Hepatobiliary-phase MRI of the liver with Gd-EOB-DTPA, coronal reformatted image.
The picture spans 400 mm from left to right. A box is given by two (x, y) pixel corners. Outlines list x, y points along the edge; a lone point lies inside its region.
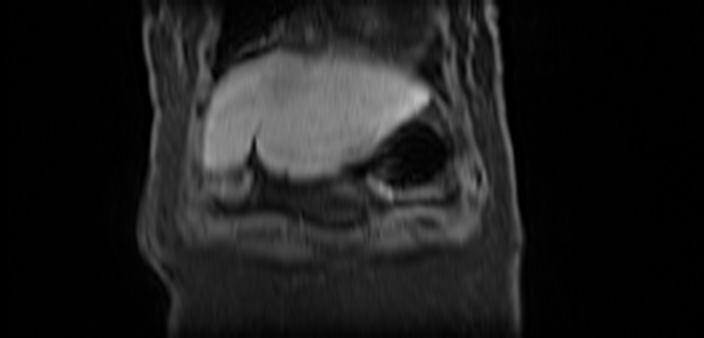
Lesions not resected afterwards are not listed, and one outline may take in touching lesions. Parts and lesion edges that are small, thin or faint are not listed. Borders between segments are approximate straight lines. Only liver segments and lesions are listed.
Segment 2: (284, 58)-(429, 105). Segment 3 lies at (256, 105)-(423, 179). Segment 4: outline (273, 53) (292, 53) (301, 64) (283, 104) (271, 120) (249, 138) (251, 146) (240, 163) (207, 168) (202, 151) (204, 117) (214, 98) (214, 85) (231, 69) (244, 69) (247, 63) (258, 63). The lesion occupies (258, 53)-(305, 94), located in segment 4, 28 mm across on this slice.